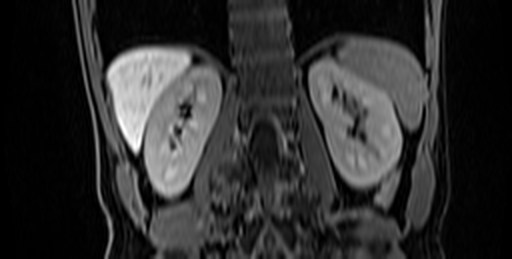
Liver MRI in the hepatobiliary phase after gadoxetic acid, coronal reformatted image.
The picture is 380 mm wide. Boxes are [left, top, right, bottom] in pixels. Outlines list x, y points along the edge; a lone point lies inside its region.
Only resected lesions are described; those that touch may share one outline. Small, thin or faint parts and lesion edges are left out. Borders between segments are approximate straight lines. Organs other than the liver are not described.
Segment 6 is seen at outline 114,97 157,97 147,114 138,149 132,148 122,132 122,126 116,116. Segment 7 lies at outline 128,49 185,49 189,63 181,75 171,80 158,96 114,96 108,79 108,69 116,57 120,57.